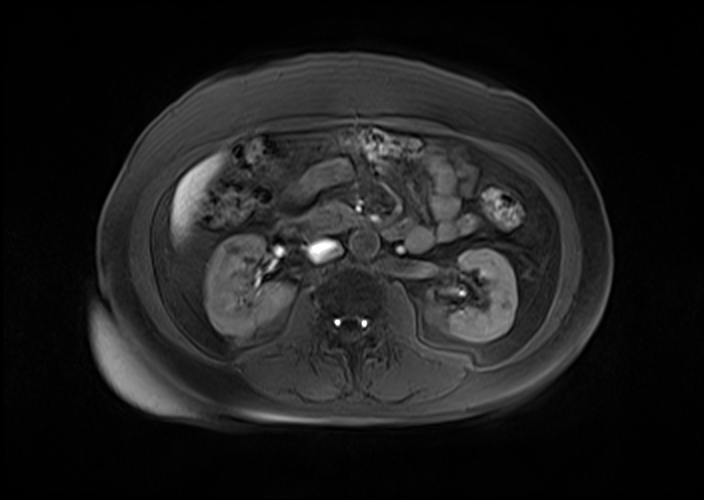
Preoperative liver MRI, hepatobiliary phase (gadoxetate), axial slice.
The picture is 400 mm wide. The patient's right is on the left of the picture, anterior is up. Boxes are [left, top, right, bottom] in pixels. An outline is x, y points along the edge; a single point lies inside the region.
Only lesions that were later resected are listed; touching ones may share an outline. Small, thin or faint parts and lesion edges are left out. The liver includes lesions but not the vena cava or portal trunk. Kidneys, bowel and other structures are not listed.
On this slice:
- Liver: outline 208,158 217,158 213,173 205,182 197,199 193,202 183,233 176,235 172,229 172,198 174,192 184,179 186,172 189,172 200,162 205,162
- Right back muscle group (paraspinal): (288, 377)
- Left back muscle group (paraspinal): (424, 378)
No resected lesion lies on this slice.